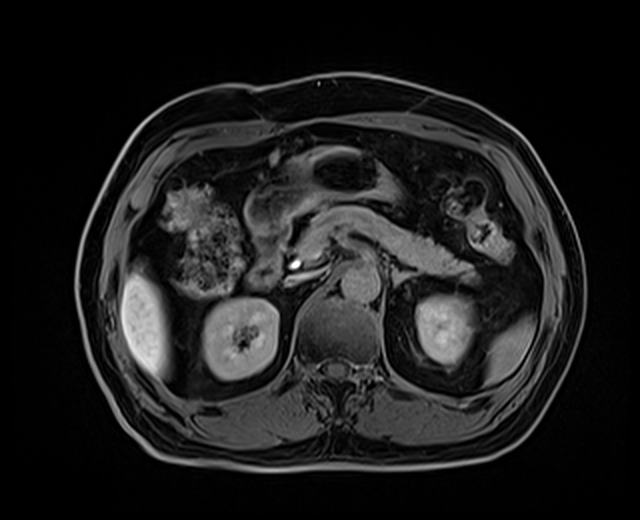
Preoperative liver MRI, hepatobiliary phase (gadoxetate), axial slice.
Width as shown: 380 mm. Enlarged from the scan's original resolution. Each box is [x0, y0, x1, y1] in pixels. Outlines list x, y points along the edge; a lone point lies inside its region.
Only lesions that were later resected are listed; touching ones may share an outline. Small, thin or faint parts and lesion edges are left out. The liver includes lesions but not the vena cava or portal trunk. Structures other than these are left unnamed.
The liver lies at [122, 274, 165, 373]. The spleen lies at outline 522,320 533,322 531,339 525,346 525,351 505,377 486,385 486,380 490,377 488,368 494,342 497,342 500,336 511,332. Right paraspinal muscle group (erector spinae): [194, 392, 333, 445]. The left paraspinal muscle group (erector spinae) lies at [342, 392, 475, 441].